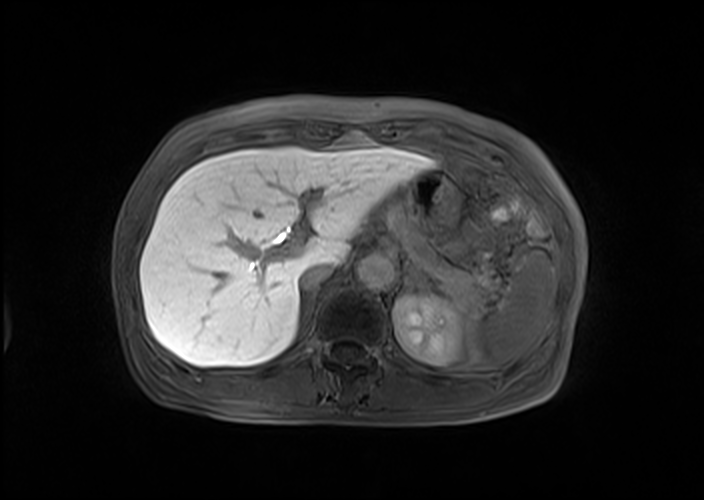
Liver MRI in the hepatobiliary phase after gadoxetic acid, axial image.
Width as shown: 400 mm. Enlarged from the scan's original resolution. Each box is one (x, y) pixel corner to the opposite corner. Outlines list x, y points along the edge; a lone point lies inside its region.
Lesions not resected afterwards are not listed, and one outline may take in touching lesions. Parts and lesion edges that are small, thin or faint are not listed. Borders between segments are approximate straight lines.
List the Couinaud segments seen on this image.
S1, S3, S4, S7 and S8.
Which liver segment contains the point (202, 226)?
S8.